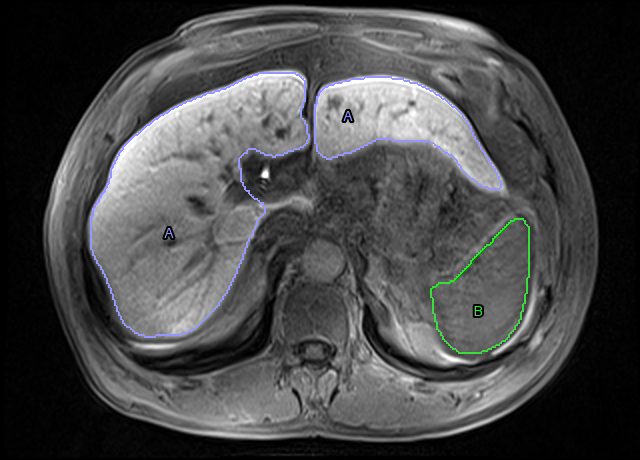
Gadoxetic acid (Gd-EOB-DTPA) enhanced liver MRI, hepatobiliary phase, axial image, with lettered outlines.
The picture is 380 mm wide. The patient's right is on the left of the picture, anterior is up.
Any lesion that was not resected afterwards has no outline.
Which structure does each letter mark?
A: liver
B: spleen